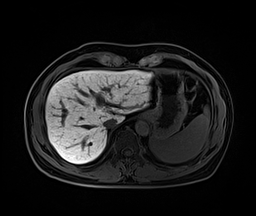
Preoperative liver MRI, hepatobiliary phase (gadoxetate), transverse slice.
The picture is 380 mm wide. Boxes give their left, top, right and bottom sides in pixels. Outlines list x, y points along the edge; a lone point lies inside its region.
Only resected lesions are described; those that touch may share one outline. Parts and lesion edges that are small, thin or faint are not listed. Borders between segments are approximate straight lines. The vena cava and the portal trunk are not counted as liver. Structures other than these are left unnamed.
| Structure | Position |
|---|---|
| liver | outline (91, 70) (113, 72) (137, 70) (150, 73) (151, 76) (148, 82) (149, 95) (146, 105) (128, 113) (124, 113) (124, 119) (122, 121) (118, 123) (112, 118) (104, 121) (102, 125) (106, 131) (106, 139) (104, 147) (94, 158) (85, 162) (76, 163) (65, 159) (57, 151) (49, 139) (45, 117) (46, 102) (51, 88) (58, 81) (73, 73) |
| spleen | outline (206, 105) (208, 106) (207, 130) (201, 146) (195, 154) (184, 160) (170, 161) (162, 158) (154, 152) (151, 147) (152, 141) (166, 141) (185, 130) (197, 116) (204, 113) (204, 107) |
No lesion that was later resected is cut by this slice.